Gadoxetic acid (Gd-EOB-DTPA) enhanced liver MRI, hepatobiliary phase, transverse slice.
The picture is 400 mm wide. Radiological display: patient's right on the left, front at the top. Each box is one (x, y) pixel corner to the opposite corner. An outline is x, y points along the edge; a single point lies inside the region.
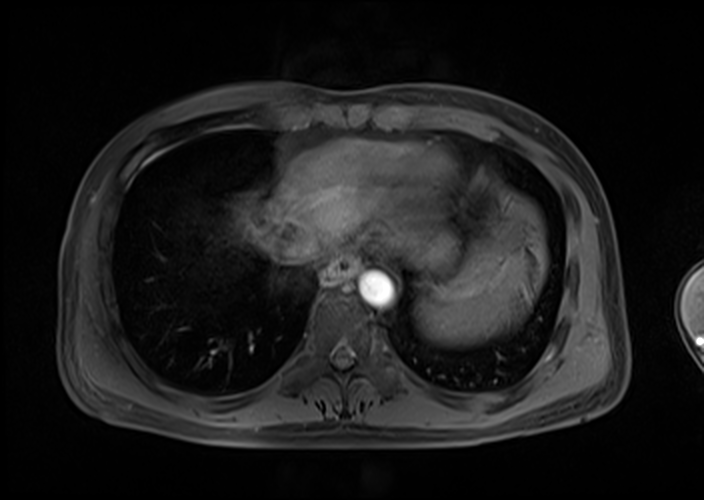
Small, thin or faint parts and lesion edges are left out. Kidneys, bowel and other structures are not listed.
{"spleen": "outline 516,258 523,260 525,273 519,303 515,304 511,319 500,323 497,329 479,333 444,333 434,329 434,314 439,314 442,308 465,304 466,300 495,290 506,266"}